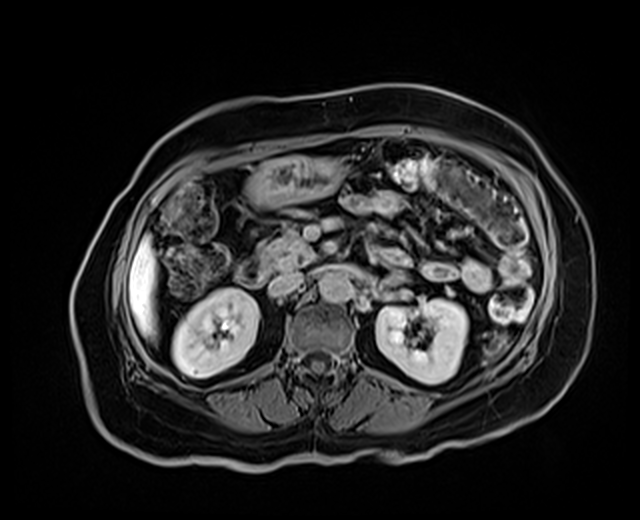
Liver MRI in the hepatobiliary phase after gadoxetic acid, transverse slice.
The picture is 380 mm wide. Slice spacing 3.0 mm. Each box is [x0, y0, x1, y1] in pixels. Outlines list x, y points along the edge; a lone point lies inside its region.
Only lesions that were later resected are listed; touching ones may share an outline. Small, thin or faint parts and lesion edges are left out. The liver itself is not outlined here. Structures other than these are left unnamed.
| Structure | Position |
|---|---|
| right back muscle group (paraspinal) | outline 272,380 281,382 288,400 292,399 296,388 309,390 311,403 299,412 295,421 270,423 269,429 252,433 226,425 208,405 212,394 249,392 |
| left back muscle group (paraspinal) | outline 356,382 387,390 394,398 425,398 429,402 427,415 415,427 391,433 360,431 355,425 336,429 330,423 332,410 326,407 324,398 330,390 343,390 344,394 349,394 |